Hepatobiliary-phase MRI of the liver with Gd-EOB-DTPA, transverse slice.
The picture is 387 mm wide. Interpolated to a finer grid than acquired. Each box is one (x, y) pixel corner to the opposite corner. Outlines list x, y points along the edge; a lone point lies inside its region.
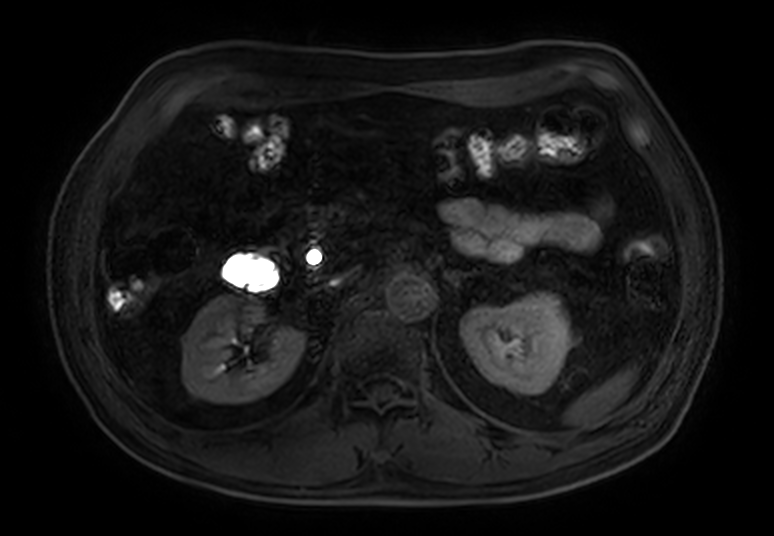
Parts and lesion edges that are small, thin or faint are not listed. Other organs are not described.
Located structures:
- Spleen: outline 624,368 635,372 635,383 609,413 588,419 579,427 568,427 564,423 564,414 584,394 589,394 608,376
- Right paraspinal muscle group: outline 314,402 331,406 336,432 346,424 367,424 375,430 369,449 357,454 353,473 302,483 238,473 210,463 206,454 212,448 241,446 267,438
- Left paraspinal muscle group: outline 426,392 460,414 481,420 477,431 496,450 527,444 547,450 549,463 525,473 452,477 400,461 390,445 390,428 400,420 425,424